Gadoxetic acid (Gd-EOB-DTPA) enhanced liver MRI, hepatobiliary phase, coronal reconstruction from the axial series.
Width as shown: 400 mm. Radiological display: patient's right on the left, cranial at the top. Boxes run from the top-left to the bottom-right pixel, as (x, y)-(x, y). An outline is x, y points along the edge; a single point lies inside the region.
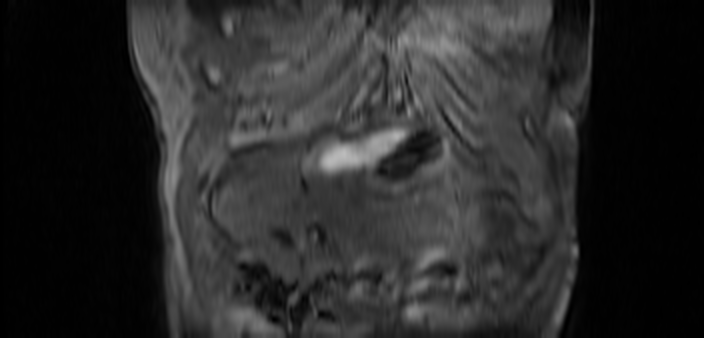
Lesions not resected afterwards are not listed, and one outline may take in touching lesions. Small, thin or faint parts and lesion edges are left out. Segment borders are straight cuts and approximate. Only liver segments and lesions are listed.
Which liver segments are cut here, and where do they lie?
Segment III (left lateral section, inferior) lies at (344, 155).